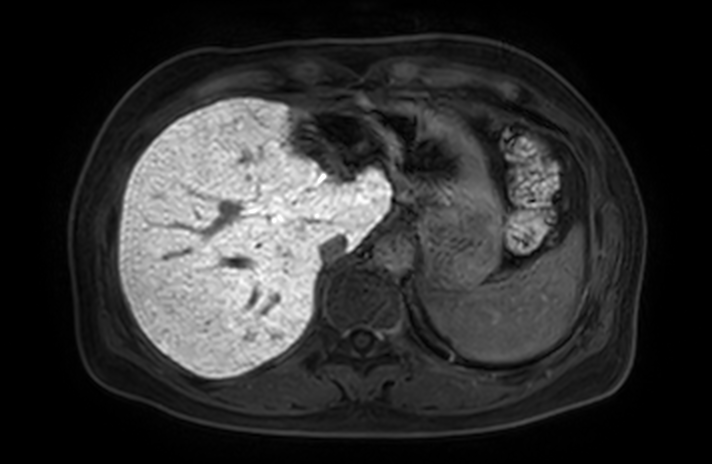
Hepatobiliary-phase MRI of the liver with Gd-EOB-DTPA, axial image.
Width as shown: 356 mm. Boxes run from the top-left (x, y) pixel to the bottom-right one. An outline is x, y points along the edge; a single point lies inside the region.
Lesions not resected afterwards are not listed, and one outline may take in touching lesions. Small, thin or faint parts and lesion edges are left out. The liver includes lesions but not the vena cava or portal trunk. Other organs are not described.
The liver lies at (120, 98) to (391, 377). The spleen lies at outline 572,230 583,234 581,289 565,325 547,347 523,357 470,357 436,325 424,301 428,290 469,294 511,282 536,260 553,254.
No lesion that was later resected is cut by this slice.